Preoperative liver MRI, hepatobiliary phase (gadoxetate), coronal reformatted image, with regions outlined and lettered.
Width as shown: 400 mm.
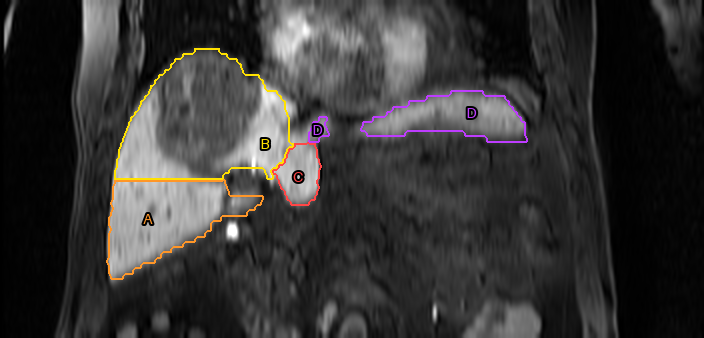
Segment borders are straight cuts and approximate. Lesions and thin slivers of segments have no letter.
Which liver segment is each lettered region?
A: segment V
B: segment VIII
C: segment I
D: segment II